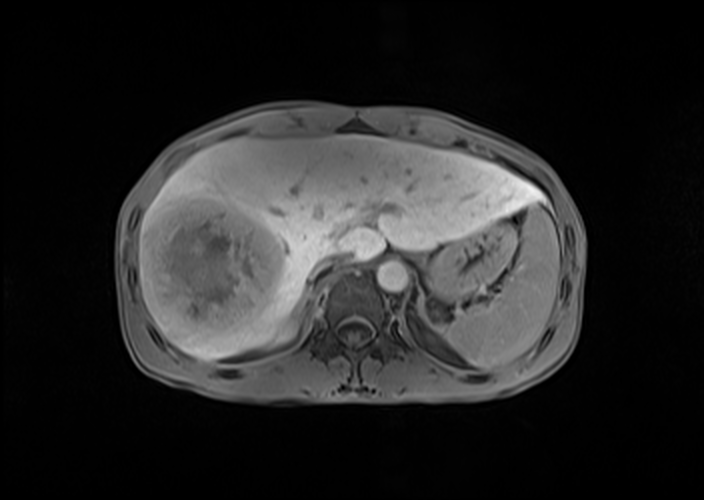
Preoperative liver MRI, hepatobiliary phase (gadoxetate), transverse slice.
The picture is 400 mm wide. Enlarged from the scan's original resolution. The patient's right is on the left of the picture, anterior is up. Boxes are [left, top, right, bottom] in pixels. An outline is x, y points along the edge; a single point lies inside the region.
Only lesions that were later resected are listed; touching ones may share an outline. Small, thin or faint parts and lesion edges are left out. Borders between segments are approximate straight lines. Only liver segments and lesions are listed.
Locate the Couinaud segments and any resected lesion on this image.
Segment I: (363, 243). Segment II lies at (427, 195). Segment IV lies at (336, 175). Segment VII lies at (216, 286). Segment VIII: (226, 175). Focal liver lesion: [142, 196, 287, 331], located in segment VII, 84 mm across on this slice, hypointense relative to the liver.